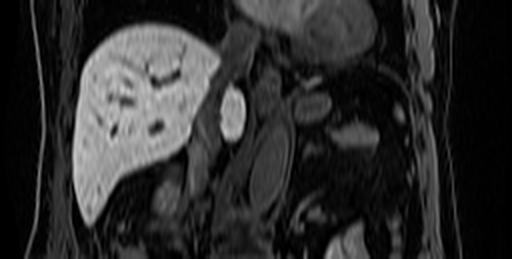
Gadoxetic acid (Gd-EOB-DTPA) enhanced liver MRI, hepatobiliary phase, coronal reconstruction from the axial series.
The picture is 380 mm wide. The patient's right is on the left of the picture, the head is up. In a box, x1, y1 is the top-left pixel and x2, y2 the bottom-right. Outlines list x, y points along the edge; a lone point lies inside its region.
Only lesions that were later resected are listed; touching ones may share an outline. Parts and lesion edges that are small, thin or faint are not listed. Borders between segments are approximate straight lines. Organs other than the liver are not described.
S1 occupies x1=218 y1=85 x2=245 y2=141. S5: x1=72 y1=105 x2=197 y2=225. S8 is seen at x1=78 y1=24 x2=217 y2=105.